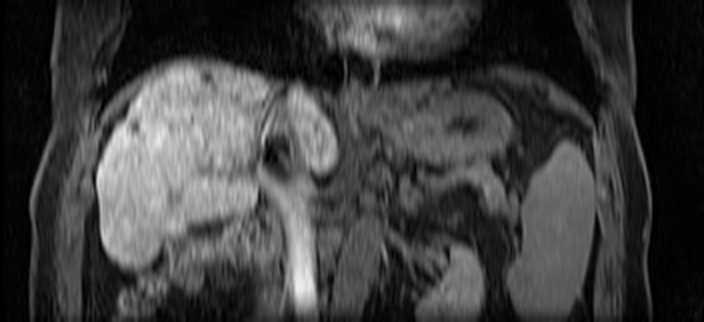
Liver MRI in the hepatobiliary phase after gadoxetic acid, coronal reconstruction from the axial series.
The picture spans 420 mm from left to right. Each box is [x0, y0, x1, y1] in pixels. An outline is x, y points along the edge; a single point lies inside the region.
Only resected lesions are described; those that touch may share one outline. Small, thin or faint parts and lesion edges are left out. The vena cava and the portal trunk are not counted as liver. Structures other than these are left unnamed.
Findings:
- Liver: [96, 60, 271, 266] and [282, 91, 337, 175]
- Spleen: [510, 146, 593, 321]